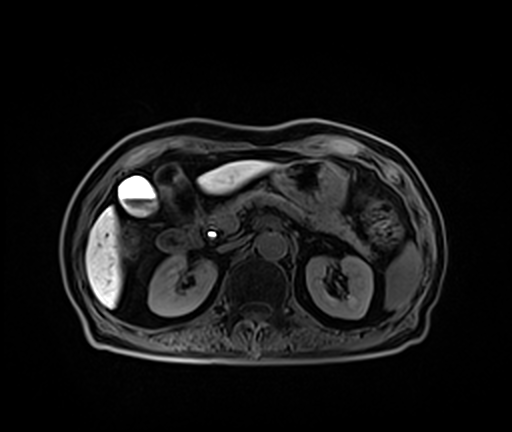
Gd-EOB-DTPA MRI, hepatobiliary phase, before liver resection, axial image.
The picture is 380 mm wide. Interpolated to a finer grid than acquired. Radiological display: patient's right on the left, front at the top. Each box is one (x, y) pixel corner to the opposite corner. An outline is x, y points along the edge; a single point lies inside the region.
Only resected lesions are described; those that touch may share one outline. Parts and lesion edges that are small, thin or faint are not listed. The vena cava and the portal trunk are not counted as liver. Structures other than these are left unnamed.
{"liver": "(86, 208) to (119, 307) and (198, 160) to (273, 193)", "spleen": "(386, 244) to (419, 309)", "right paraspinal muscle group (erector spinae)": "(152, 326) to (243, 351)", "left paraspinal muscle group (erector spinae)": "(264, 328) to (361, 351)"}
No lesion that was later resected is cut by this slice.